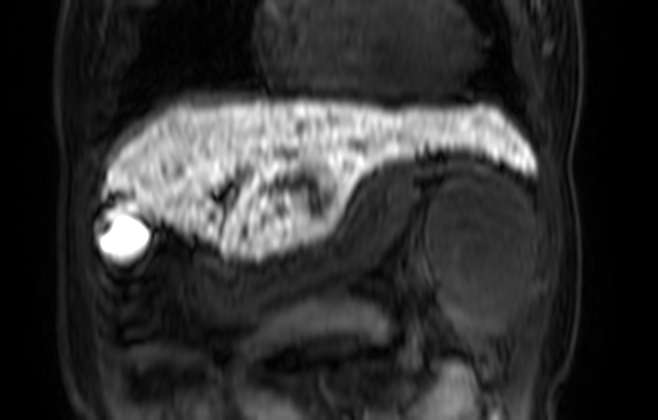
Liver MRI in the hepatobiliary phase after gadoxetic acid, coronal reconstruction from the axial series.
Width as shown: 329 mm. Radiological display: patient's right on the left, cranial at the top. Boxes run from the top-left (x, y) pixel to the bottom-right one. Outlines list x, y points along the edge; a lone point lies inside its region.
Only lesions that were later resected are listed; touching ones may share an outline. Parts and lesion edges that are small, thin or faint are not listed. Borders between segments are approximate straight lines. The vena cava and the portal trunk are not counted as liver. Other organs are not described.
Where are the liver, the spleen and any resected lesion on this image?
Liver: outline 193,88 283,100 374,100 389,108 492,100 527,137 539,174 521,175 480,151 401,155 355,185 341,213 345,218 329,229 330,239 237,263 192,235 145,223 144,205 124,191 109,191 102,178 112,153 124,146 118,141 125,132 138,132 135,124. Spleen: outline 459,160 482,168 483,184 516,192 537,225 535,282 521,314 495,323 496,331 469,331 464,319 446,314 438,298 444,285 422,254 430,201. The focal liver lesion lies at outline 305,168 313,169 305,173 307,176 318,176 325,181 321,185 321,190 328,192 328,195 299,195 290,186 290,181 296,173 302,172, lying in Couinaud segment III with extension into Couinaud segment II, 20 mm across on this slice, darker than the surrounding parenchyma.